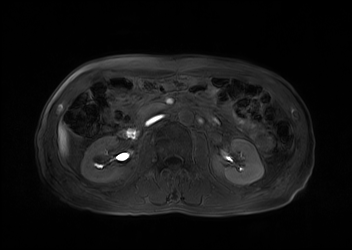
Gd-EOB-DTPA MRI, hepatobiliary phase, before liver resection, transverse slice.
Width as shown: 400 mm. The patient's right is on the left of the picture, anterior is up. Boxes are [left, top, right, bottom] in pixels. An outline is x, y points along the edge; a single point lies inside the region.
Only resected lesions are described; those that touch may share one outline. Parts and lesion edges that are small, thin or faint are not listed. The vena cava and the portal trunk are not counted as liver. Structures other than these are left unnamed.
{"liver": "outline 59,125 61,125 63,127 66,133 66,151 62,151 60,148 59,138 58,137", "right paraspinal muscle group": "(158, 193)", "left paraspinal muscle group": "(195, 192)"}
No lesion that was later resected is cut by this slice.